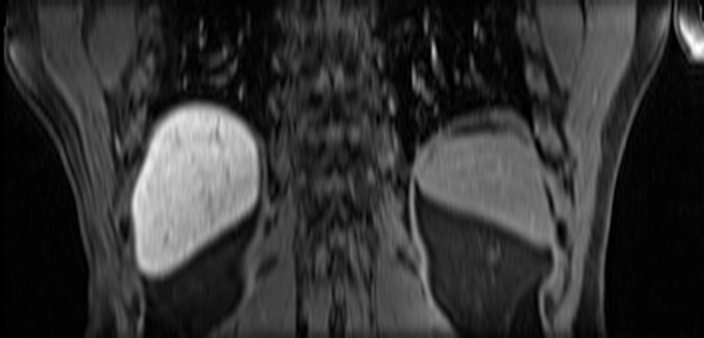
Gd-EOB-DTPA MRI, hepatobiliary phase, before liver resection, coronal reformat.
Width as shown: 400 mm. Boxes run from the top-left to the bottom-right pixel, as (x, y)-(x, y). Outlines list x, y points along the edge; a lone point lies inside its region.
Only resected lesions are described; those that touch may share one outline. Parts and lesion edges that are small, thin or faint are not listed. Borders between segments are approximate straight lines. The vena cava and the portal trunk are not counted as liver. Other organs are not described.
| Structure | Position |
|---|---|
| liver | (130, 106)-(259, 279) |
| spleen | (420, 137)-(545, 242) |